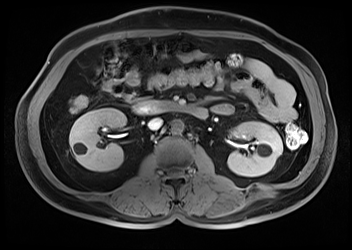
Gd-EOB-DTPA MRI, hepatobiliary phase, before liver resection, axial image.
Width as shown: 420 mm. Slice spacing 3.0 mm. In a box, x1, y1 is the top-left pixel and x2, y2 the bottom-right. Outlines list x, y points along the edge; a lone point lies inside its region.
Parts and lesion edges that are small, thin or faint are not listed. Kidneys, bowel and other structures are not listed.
On this slice:
- Right paraspinal muscle group: outline 151,183 157,183 161,188 168,186 172,189 173,199 168,201 168,206 165,213 157,215 150,214 145,217 134,216 119,210 113,203 113,197 126,189
- Left paraspinal muscle group: outline 194,182 200,182 208,185 219,185 232,190 237,190 243,194 244,202 238,208 217,216 207,216 205,213 187,213 184,208 185,203 180,196 180,189 186,184 192,185